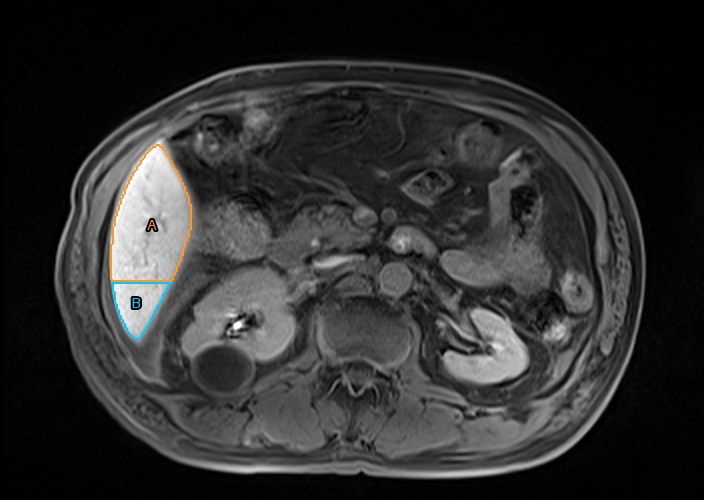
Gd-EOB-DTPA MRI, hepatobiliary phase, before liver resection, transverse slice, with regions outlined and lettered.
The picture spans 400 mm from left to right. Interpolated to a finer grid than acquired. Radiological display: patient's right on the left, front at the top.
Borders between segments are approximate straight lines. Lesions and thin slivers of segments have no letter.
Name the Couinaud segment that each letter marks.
A: segment 5
B: segment 6